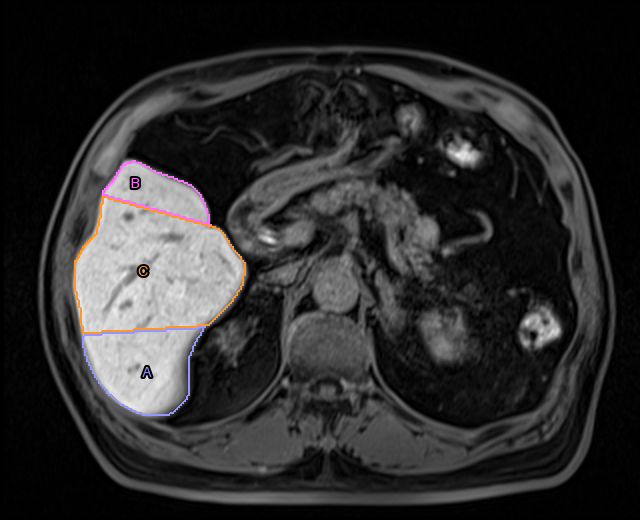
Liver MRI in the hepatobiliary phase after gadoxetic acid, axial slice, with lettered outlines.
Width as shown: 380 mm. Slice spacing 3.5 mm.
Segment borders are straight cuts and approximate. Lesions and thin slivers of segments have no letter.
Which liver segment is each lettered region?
A: segment VI
B: segment IV
C: segment V